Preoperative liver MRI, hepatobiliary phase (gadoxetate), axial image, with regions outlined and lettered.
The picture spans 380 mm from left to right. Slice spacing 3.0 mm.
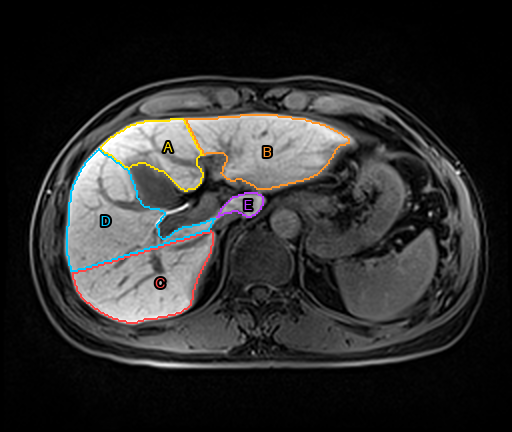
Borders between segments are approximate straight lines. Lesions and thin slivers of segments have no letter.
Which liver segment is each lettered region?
A: Couinaud segment IV
B: Couinaud segment III
C: Couinaud segment VI
D: Couinaud segment V
E: Couinaud segment I